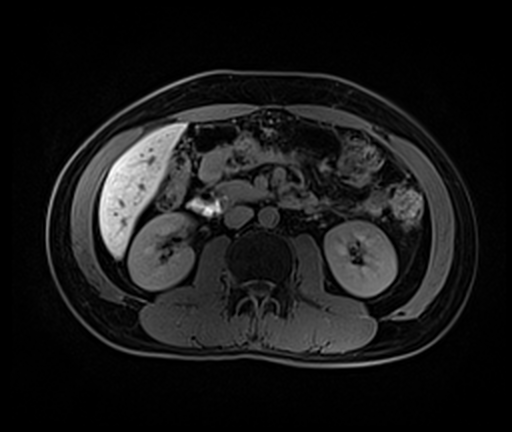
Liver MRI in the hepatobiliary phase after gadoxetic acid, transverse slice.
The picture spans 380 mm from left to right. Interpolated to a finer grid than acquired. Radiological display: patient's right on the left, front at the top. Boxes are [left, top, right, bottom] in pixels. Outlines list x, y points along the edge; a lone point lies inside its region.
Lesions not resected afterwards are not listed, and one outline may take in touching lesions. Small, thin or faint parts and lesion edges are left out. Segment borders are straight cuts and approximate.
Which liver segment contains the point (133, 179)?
Segment 5.
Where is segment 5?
Outline 170,124 183,124 183,131 171,148 155,191 141,211 130,211 100,203 104,184 112,166 142,138.
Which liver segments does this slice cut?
Segments 5 and 6.
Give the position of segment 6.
[100, 204, 139, 257].
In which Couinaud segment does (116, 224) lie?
Segment 6.